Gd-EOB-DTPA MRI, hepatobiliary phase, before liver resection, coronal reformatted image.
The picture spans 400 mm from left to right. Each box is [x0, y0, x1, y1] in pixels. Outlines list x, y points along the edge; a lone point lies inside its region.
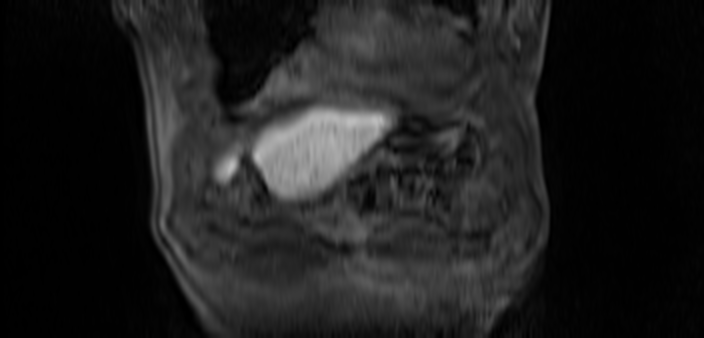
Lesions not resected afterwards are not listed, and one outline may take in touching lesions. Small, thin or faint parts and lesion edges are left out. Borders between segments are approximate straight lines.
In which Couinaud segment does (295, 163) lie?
Segment III.
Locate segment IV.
(228, 154).
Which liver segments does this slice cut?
Segments II, III and IV.